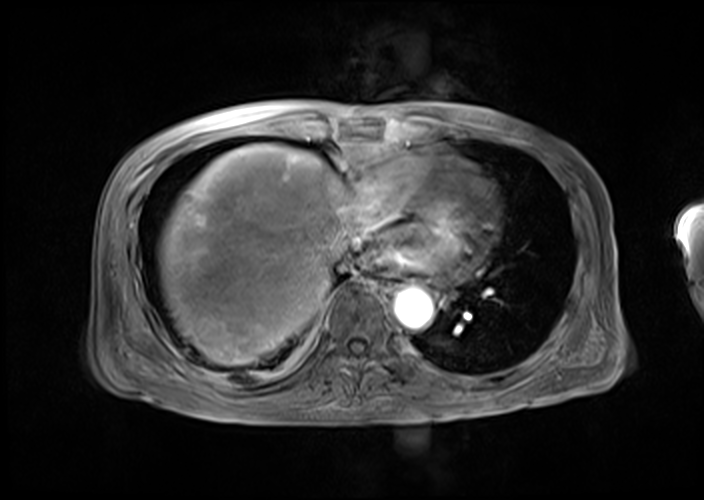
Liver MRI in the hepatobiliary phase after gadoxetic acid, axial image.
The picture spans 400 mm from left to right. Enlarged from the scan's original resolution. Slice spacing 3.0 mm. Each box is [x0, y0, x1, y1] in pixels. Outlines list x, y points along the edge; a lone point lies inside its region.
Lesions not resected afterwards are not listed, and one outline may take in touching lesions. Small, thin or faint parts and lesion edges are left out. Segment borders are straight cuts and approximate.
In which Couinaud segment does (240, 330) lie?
Segment VII.
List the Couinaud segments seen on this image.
Segments IV, VII and VIII.
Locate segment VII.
Outline 328,282 331,287 309,321 281,345 249,363 220,363 206,357 184,335 172,311 172,306.
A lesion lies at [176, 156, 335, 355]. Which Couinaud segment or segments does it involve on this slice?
Segment VIII with extension into segment VII.
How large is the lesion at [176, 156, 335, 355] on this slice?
About 122 mm.
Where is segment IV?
Outline 276,146 311,156 321,164 324,170 333,174 335,189 343,204 343,223 341,227 328,211 328,208 320,201 320,198 310,189 310,186 300,177 300,174 290,165 290,162 280,153.
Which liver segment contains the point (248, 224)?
Segment VIII.